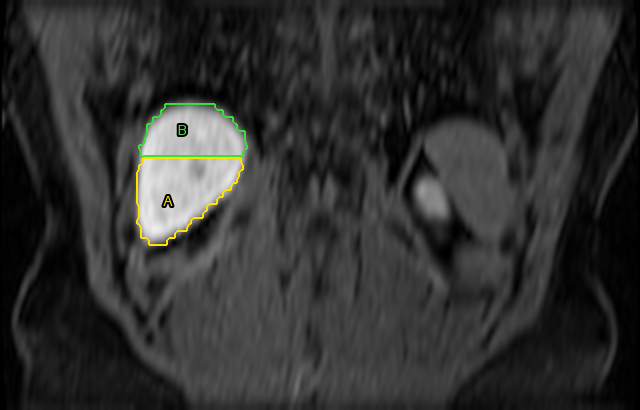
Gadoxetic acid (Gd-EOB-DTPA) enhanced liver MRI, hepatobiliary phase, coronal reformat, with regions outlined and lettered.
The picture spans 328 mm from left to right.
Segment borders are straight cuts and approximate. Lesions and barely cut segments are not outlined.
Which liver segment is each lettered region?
A: S6
B: S7